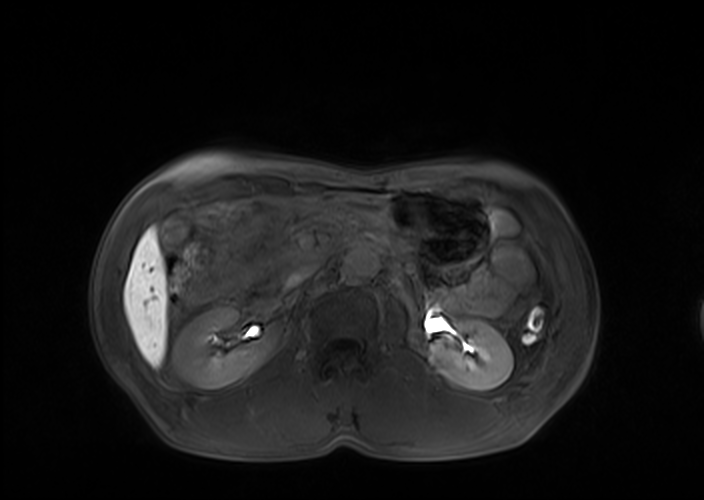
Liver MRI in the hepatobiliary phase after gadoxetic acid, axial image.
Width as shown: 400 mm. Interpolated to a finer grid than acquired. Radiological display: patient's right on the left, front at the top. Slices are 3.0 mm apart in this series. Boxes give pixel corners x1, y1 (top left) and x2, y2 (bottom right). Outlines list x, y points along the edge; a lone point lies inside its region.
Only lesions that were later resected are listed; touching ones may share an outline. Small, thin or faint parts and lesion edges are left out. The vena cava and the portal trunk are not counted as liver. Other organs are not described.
Liver: outline 150,228 155,234 165,274 165,349 159,365 150,365 146,361 124,313 126,276 134,252. Right paraspinal muscle group: (297, 409). Left paraspinal muscle group: outline 380,372 393,372 402,382 438,392 453,388 479,394 491,400 495,415 475,437 444,443 443,447 430,447 419,439 370,437 360,429 350,384 358,376 371,380.
No resected lesion lies on this slice.